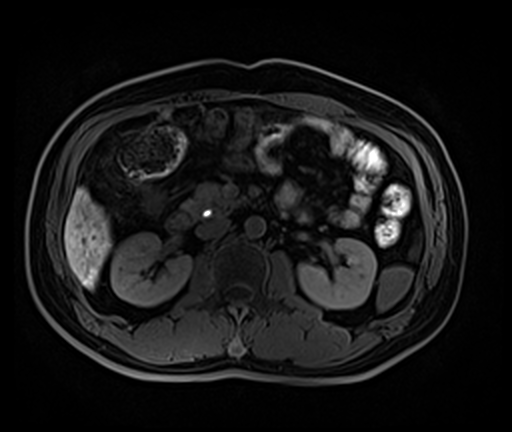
Gadoxetic acid (Gd-EOB-DTPA) enhanced liver MRI, hepatobiliary phase, axial image.
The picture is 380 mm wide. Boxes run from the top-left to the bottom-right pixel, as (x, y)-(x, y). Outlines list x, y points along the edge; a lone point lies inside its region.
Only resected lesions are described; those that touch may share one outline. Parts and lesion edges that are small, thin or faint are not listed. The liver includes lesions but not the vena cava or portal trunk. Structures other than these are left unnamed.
The liver occupies outline (76, 190) (87, 192) (107, 224) (109, 247) (91, 287) (86, 287) (74, 273) (66, 253) (66, 218). The spleen is seen at outline (394, 268) (411, 270) (413, 272) (413, 283) (389, 307) (386, 307) (383, 311) (378, 311) (376, 306) (378, 305) (382, 272). The right paraspinal muscle group (erector spinae) is seen at outline (188, 310) (210, 314) (217, 312) (229, 320) (229, 341) (221, 344) (219, 355) (154, 359) (138, 353) (132, 345) (134, 334) (142, 326) (156, 320) (177, 322). The left paraspinal muscle group (erector spinae) is seen at outline (272, 310) (286, 314) (305, 312) (330, 328) (341, 326) (351, 334) (349, 347) (337, 357) (319, 363) (294, 363) (293, 357) (262, 359) (254, 355) (254, 350) (244, 341) (244, 322) (250, 318) (269, 318).